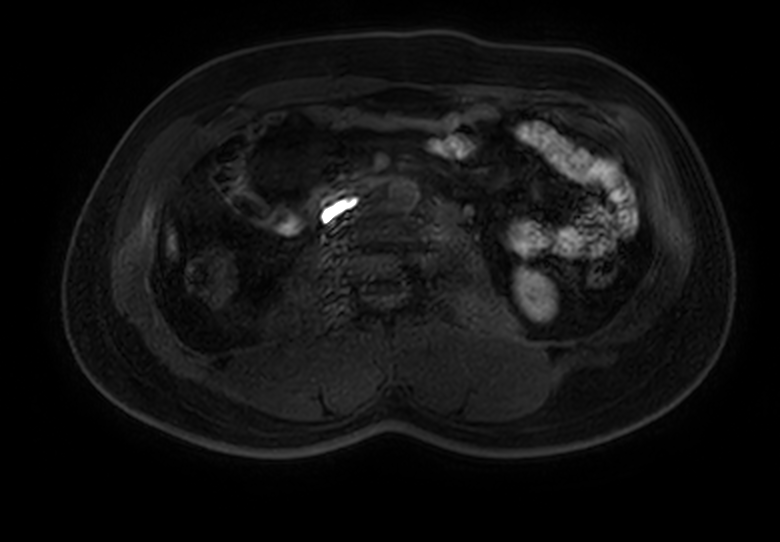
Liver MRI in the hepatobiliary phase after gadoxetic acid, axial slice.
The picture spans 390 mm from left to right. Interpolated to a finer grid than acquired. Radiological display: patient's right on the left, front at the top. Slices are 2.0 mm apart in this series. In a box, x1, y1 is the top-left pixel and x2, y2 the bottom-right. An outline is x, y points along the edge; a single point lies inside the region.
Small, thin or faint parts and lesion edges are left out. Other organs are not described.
The right paraspinal musculature lies at outline 360,318 379,320 389,346 389,373 347,413 282,415 271,407 238,397 224,381 226,368 238,358 325,336. The left paraspinal musculature lies at outline 408,318 429,318 541,350 549,368 547,395 533,411 507,419 470,419 467,415 448,417 440,413 422,401 418,390 404,379 398,330.